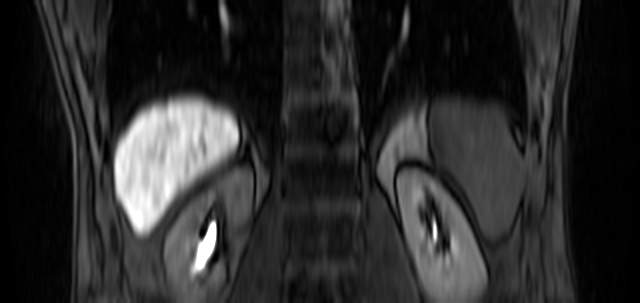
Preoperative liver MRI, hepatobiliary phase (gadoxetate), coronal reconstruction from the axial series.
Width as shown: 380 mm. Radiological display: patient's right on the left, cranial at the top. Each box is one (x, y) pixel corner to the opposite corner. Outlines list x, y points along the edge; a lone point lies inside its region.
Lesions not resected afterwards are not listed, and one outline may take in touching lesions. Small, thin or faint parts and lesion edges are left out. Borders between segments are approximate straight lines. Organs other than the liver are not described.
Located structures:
- Segment 6: outline 135,121 234,121 237,127 235,150 231,150 224,161 210,166 208,171 195,176 177,191 159,220 143,236 134,230 116,190 114,175 116,152
- Segment 7: outline 179,96 198,96 211,106 222,106 233,120 136,120 147,106 162,106 165,101 176,101
This slice passes through no resected lesion.